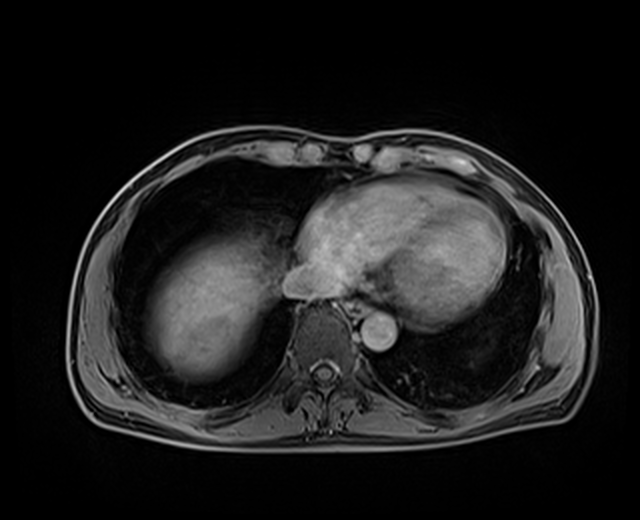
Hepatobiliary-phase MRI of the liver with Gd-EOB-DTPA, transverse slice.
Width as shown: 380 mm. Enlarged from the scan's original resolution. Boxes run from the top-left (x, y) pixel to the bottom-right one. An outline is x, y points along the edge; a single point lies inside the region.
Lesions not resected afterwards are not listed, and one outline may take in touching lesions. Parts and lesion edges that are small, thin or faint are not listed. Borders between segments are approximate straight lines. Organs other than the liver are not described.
Couinaud segment VII lies at (200, 323). Couinaud segment VIII lies at (224, 271).